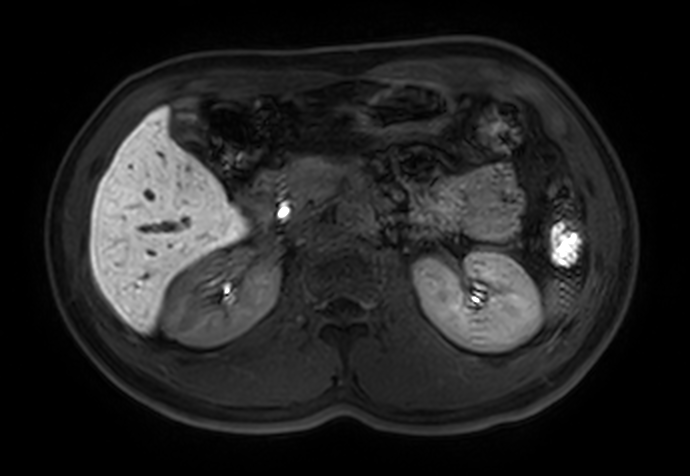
Gadoxetic acid (Gd-EOB-DTPA) enhanced liver MRI, hepatobiliary phase, transverse slice.
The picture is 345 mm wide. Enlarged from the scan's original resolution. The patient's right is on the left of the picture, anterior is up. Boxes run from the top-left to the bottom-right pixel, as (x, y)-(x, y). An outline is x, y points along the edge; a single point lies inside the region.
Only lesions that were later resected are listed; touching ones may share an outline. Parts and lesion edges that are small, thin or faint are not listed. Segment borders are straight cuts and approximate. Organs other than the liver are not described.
{"segment V (right anterior section, inferior)": "(90, 108)-(241, 237)", "segment VI (right posterior section, inferior)": "outline (90, 234) (235, 239) (184, 265) (167, 282) (151, 327) (140, 331) (118, 313) (100, 289) (90, 259)"}
No lesion that was later resected is cut by this slice.